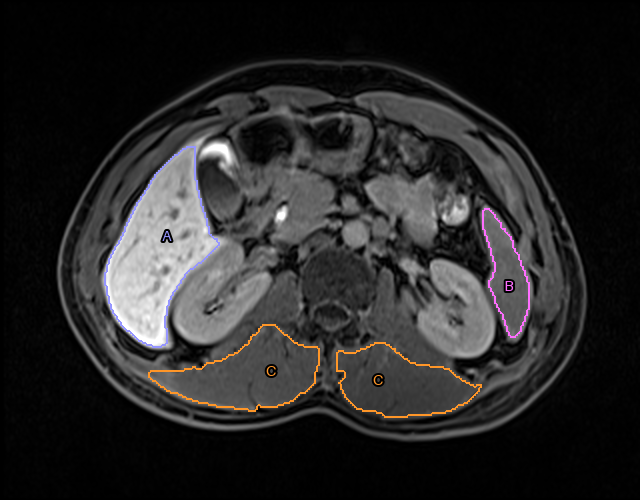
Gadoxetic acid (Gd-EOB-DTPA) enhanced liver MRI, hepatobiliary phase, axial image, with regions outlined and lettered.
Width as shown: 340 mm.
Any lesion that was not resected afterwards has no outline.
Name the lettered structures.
A: liver
B: spleen
C: paraspinal muscle group (erector spinae)